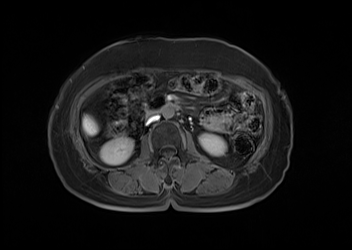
Gd-EOB-DTPA MRI, hepatobiliary phase, before liver resection, axial image.
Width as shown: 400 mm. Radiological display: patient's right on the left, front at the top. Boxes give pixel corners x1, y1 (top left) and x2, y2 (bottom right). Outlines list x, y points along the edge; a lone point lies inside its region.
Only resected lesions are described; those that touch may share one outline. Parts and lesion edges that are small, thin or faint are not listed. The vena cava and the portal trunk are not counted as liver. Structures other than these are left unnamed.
The liver lies at x1=82 y1=112 x2=98 y2=135. The right paraspinal musculature is seen at x1=109 y1=164 x2=165 y2=194. The left paraspinal musculature occupies x1=174 y1=162 x2=231 y2=192.